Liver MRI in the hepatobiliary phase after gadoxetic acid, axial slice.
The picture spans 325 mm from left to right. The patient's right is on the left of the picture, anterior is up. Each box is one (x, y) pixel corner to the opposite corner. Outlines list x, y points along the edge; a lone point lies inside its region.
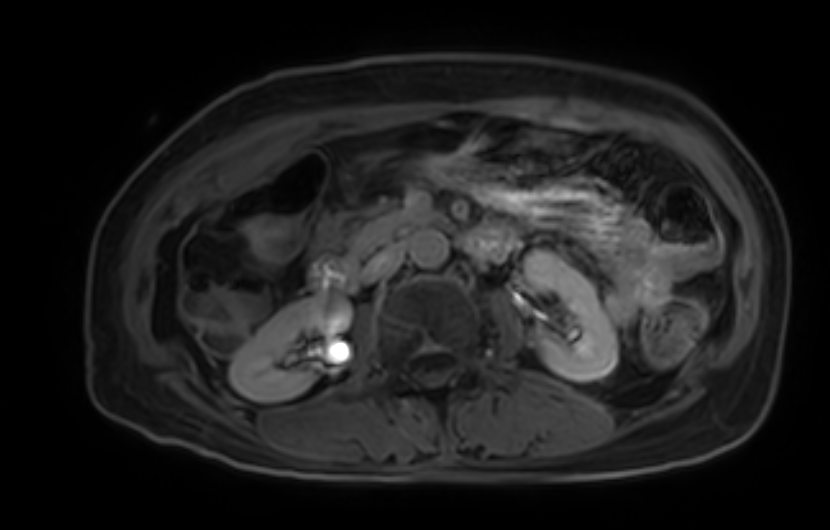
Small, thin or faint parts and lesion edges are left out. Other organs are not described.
Anatomy and findings:
- Right back muscle group (paraspinal): outline 348,404 374,407 390,427 398,407 421,409 434,450 417,447 401,464 394,452 377,462 352,436 361,459 332,461 292,454 261,436 260,412
- Left back muscle group (paraspinal): outline 509,393 525,393 563,407 597,409 607,416 610,431 600,443 572,452 529,457 535,447 530,441 522,454 481,458 485,445 467,446 456,410 490,397 489,413 494,416 500,399